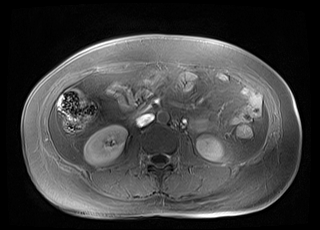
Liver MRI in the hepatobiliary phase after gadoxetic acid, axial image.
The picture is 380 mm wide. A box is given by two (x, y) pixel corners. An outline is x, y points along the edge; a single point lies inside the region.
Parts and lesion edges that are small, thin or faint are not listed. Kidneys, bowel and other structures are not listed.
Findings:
- Right paraspinal musculature: outline (108, 170) (149, 176) (155, 181) (156, 186) (150, 194) (148, 193) (143, 197) (130, 194) (122, 197) (112, 194) (100, 188) (92, 179) (94, 172)
- Left paraspinal musculature: outline (215, 165) (225, 166) (229, 170) (229, 174) (227, 179) (212, 191) (196, 196) (182, 195) (177, 198) (169, 194) (165, 189) (166, 178) (171, 174) (181, 172) (183, 170) (192, 172) (194, 170) (204, 169)